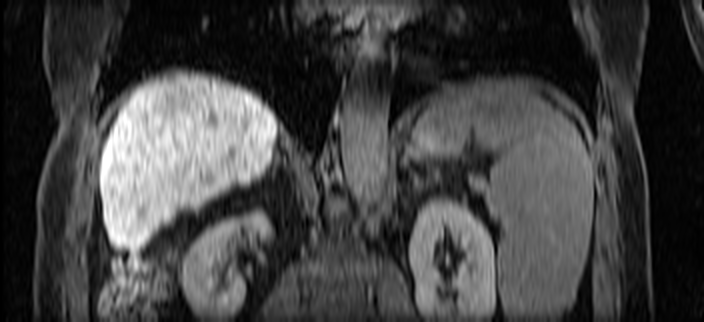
Preoperative liver MRI, hepatobiliary phase (gadoxetate), coronal reconstruction from the axial series.
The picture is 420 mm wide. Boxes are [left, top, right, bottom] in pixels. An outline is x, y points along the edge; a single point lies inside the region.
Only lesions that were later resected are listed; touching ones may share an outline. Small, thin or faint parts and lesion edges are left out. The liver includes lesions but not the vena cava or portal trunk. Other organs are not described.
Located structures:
- Liver: [100, 70, 275, 251]
- Spleen: [442, 81, 589, 321]